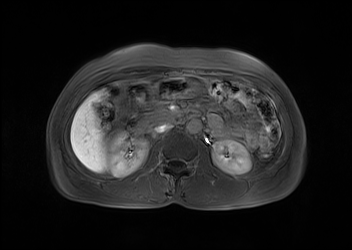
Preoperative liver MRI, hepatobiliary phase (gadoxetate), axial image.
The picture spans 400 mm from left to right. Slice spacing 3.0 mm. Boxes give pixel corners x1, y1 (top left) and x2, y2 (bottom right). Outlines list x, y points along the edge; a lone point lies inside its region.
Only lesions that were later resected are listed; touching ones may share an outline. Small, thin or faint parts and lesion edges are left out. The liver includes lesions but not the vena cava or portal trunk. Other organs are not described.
{"liver": "outline 93,94 96,94 96,96 91,100 90,106 95,117 98,137 104,155 104,165 101,170 93,170 82,163 77,157 71,142 71,132 75,115 81,105", "right paraspinal muscle group": "(149, 187)", "left paraspinal muscle group": "(201, 190)"}